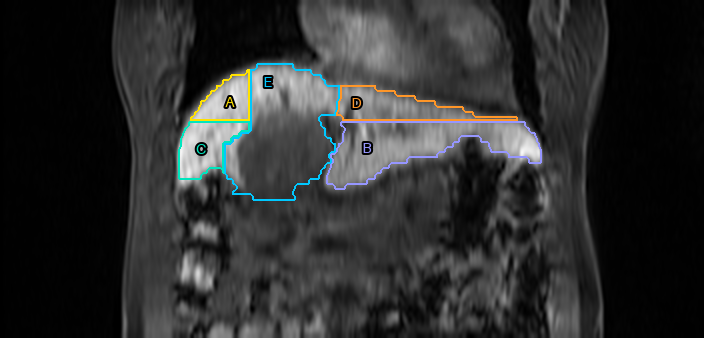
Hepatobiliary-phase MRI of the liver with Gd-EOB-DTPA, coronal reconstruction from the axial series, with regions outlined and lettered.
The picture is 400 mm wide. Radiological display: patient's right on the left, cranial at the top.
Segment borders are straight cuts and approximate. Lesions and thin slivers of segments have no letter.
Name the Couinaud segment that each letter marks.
A: segment VIII
B: segment III
C: segment V
D: segment II
E: segment IV